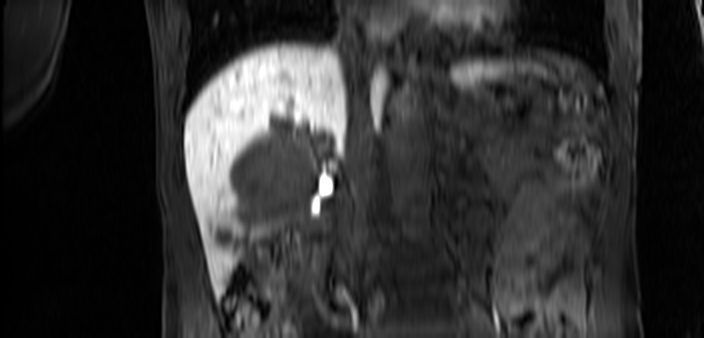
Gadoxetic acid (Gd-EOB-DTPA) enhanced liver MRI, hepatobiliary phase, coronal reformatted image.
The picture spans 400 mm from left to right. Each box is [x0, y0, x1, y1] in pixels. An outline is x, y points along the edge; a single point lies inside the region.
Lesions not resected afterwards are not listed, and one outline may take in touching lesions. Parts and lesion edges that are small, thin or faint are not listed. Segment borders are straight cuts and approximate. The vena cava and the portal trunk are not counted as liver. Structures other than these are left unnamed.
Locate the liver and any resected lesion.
The liver is seen at outline 267,42 322,42 337,54 345,91 345,125 340,136 332,131 323,133 323,178 319,180 323,215 312,216 306,226 283,226 258,242 249,242 235,260 217,300 186,172 186,117 211,79 243,53 264,48 and outline 373,69 387,70 387,88 383,96 381,120 379,122 378,131 374,130 374,122 372,120 372,112 368,98 368,91 370,88 370,80 and outline 467,58 496,58 499,63 510,63 511,67 496,78 481,78 479,83 454,83 454,64 464,63. The hepatic lesion is seen at outline 267,132 296,132 315,149 317,178 303,202 311,220 296,226 245,226 229,239 232,247 221,247 216,228 236,227 244,209 230,188 230,165 244,157 253,137, lying in Couinaud segment V, measuring 78 mm on this slice, hypointense to the surrounding liver.